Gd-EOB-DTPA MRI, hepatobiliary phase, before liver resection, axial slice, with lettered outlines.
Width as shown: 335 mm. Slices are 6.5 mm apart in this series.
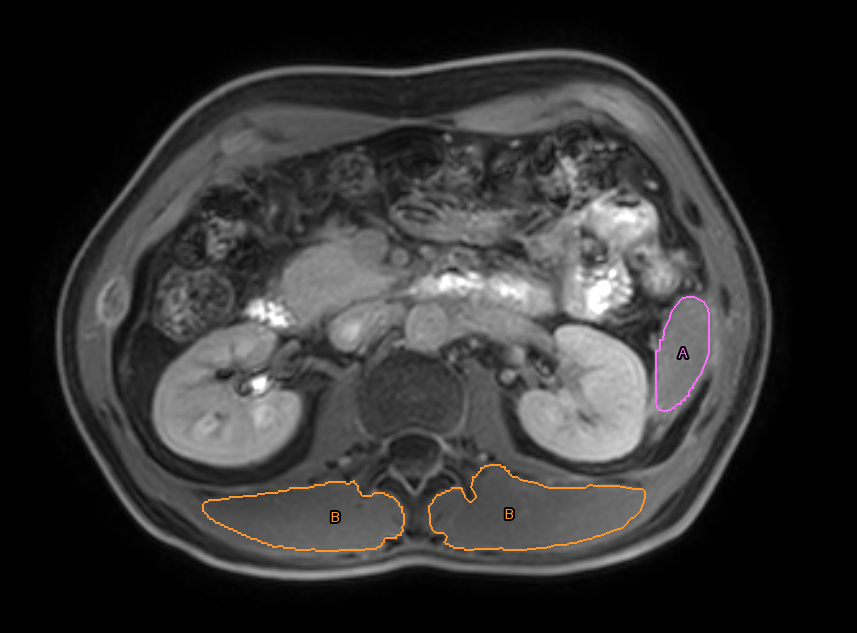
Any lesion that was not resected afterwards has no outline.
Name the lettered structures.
A: spleen
B: paraspinal muscle group